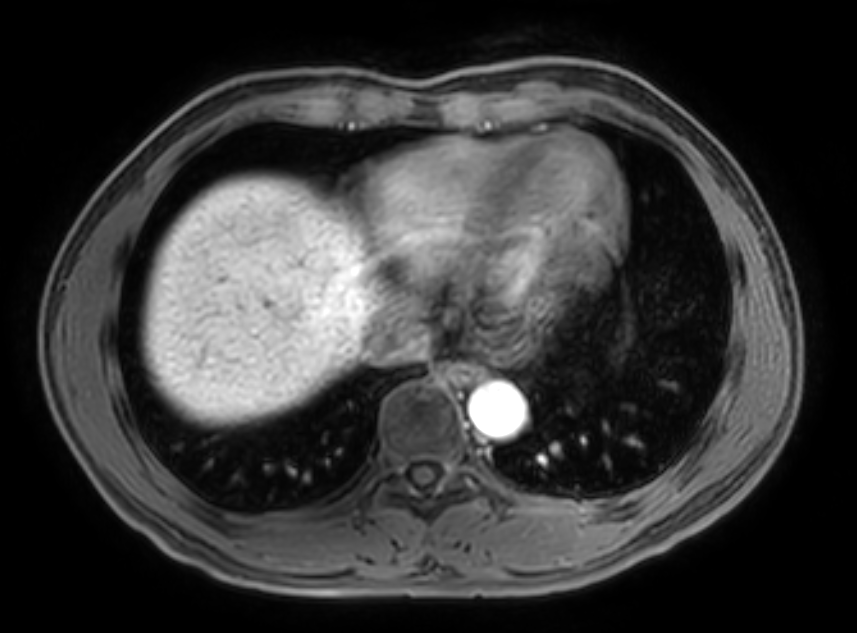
Gadoxetic acid (Gd-EOB-DTPA) enhanced liver MRI, hepatobiliary phase, axial image.
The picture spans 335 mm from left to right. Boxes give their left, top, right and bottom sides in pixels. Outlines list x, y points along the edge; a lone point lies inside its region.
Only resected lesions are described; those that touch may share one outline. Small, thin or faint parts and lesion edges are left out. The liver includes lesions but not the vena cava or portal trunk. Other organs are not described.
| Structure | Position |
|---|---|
| liver | left=144, top=177, right=367, bottom=426 |
No lesion that was later resected is cut by this slice.